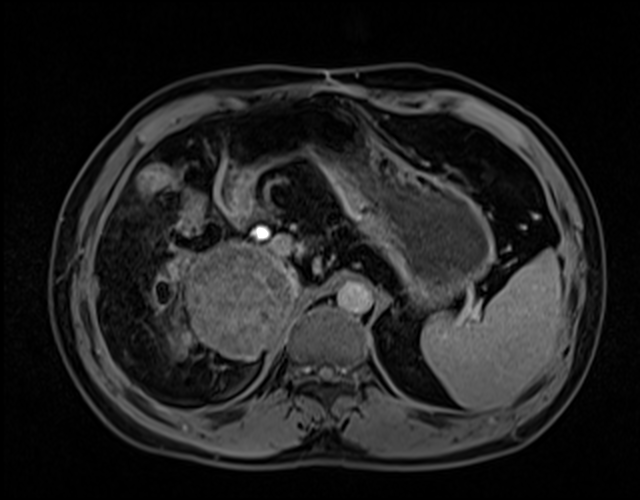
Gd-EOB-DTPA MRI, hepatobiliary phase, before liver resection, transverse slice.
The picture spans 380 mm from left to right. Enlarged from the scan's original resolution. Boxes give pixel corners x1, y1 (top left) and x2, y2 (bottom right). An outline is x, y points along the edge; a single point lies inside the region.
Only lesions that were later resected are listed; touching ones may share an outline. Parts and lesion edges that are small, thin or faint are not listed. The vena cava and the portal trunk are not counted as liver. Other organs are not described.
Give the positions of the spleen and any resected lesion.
The spleen lies at x1=422 y1=252 x2=559 y2=405. The lesion lies at x1=186 y1=240 x2=301 y2=359, longest diameter 74 mm here.